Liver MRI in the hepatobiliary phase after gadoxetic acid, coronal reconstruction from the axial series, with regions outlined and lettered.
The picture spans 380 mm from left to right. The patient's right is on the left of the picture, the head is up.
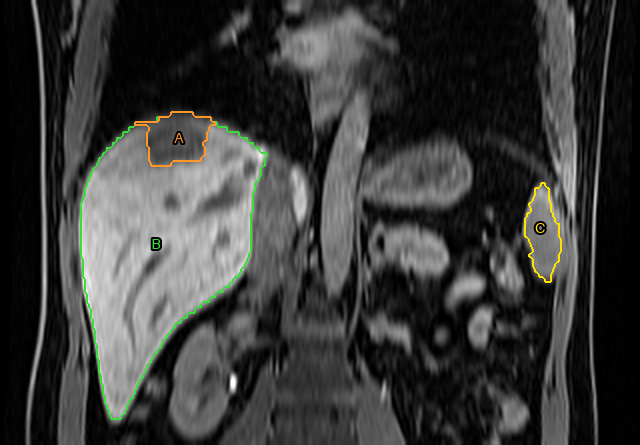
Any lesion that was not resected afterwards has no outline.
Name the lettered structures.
A: lesion (later resected)
B: liver
C: spleen